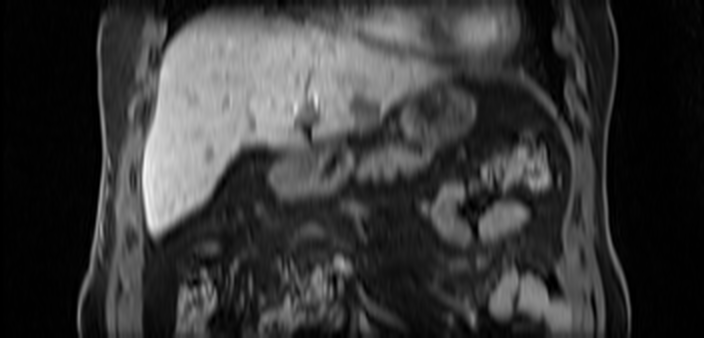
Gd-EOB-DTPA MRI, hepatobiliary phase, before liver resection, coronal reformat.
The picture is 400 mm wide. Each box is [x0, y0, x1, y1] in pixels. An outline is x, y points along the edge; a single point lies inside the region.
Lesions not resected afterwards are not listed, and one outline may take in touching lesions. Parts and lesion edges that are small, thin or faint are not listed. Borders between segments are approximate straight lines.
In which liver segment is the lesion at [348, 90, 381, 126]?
Segment 2, extending into segment 3.
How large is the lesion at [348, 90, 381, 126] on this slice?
About 25 mm.
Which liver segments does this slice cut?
Segments 2, 3, 4, 5 and 8.
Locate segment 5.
Outline 239,142 239,152 229,159 208,200 191,210 188,216 182,216 168,231 148,230 146,196 142,194 142,154 146,143.
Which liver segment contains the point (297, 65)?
Segment 4.
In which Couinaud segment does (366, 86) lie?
Segment 2.
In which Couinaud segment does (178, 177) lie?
Segment 5.
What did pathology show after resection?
Hepatic metastasis.